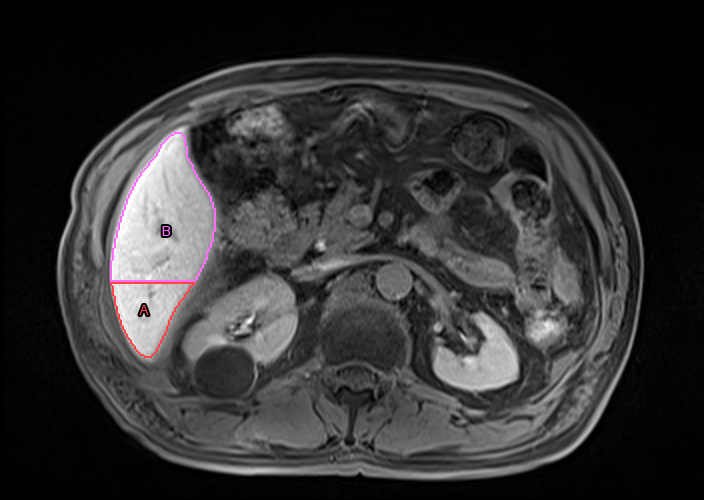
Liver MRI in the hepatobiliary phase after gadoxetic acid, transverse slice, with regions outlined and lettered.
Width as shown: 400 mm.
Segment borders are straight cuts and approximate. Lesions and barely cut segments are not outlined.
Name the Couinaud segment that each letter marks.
A: S6
B: S5